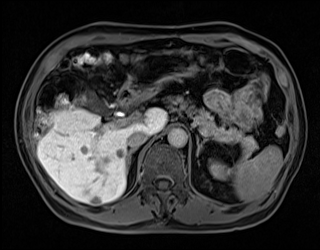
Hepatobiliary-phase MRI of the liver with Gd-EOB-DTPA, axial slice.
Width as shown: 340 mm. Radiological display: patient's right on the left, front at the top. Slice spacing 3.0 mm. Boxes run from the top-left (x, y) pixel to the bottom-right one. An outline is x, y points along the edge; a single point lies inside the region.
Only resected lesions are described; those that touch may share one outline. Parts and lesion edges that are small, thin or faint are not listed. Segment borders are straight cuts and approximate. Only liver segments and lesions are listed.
On this slice:
- S1: (157, 118)
- S5: (74, 123)
- S6: (93, 170)
- Lesion 1: (79, 145) to (88, 154); lying in S6; measuring 11 mm on this slice; hypointense to the surrounding liver
- Lesion 2: (82, 188) to (90, 197) and (89, 195) to (101, 205); in S6; longest diameter 14 mm here (largest piece); hypointense to the surrounding liver
- Lesion 3: (116, 148) to (123, 158); lying in S6; longest diameter 12 mm here; darker than the surrounding parenchyma